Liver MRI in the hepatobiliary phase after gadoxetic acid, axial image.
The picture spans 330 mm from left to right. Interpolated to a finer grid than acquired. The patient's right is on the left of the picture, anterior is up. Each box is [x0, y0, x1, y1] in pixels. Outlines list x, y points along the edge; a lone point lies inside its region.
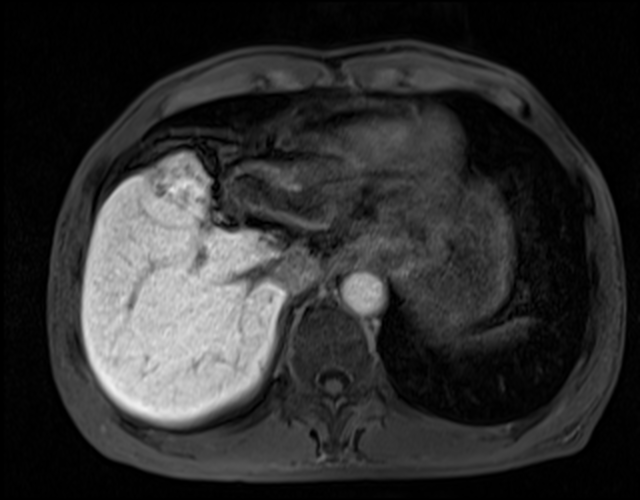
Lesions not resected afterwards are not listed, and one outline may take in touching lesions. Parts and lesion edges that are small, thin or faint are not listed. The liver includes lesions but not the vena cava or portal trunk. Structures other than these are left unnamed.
The liver lies at outline 184,148 199,154 213,178 209,213 228,230 255,228 275,240 279,255 250,269 249,273 257,272 277,280 285,288 285,297 275,314 273,347 257,387 235,405 199,421 168,425 144,419 126,409 92,373 82,339 82,274 90,245 88,236 112,190 130,174.